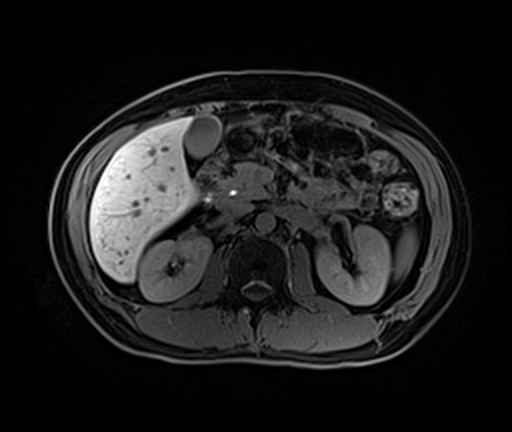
Gd-EOB-DTPA MRI, hepatobiliary phase, before liver resection, axial image.
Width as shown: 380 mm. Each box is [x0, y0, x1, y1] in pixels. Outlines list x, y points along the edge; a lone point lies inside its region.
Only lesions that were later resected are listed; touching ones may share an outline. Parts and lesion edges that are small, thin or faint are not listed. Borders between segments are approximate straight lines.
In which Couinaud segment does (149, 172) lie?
Segment 5.
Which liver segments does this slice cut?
Segments 5 and 6.
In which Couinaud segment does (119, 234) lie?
Segment 6.
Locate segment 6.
Outline 92,204 181,213 145,242 135,264 133,281 118,281 106,273 96,259 90,237.